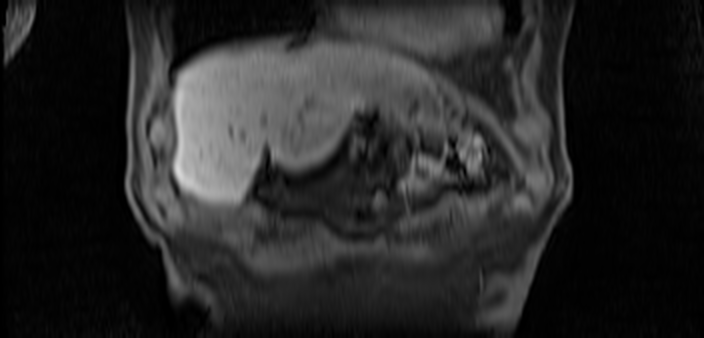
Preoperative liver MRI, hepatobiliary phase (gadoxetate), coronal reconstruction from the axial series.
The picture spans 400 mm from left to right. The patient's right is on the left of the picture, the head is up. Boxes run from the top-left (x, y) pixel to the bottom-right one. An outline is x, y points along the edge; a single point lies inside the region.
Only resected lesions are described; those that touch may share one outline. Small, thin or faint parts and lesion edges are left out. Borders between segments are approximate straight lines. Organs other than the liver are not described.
Segment II (left lateral section, superior): outline 313,42 358,42 361,48 391,48 393,53 412,58 419,64 425,75 423,83 411,83 408,89 389,89 386,94 371,94 366,100 292,99 300,93 312,67. Segment III (left lateral section, inferior) is seen at outline 287,100 364,100 365,104 355,112 347,130 341,133 339,146 329,157 321,157 308,173 287,173 276,162 282,146. Segment IV (left medial section) is seen at outline 247,42 265,48 310,42 313,51 299,93 285,101 279,157 259,149 241,209 227,210 205,205 174,178 176,91 197,58.